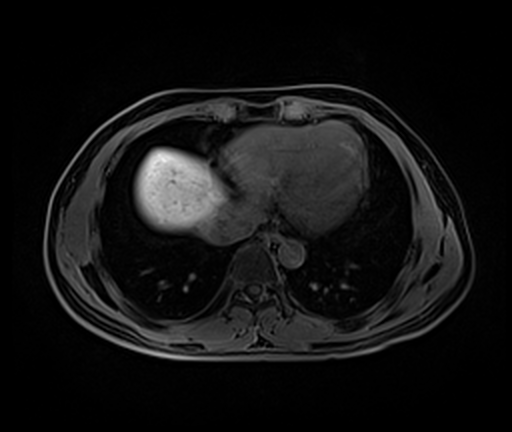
Gadoxetic acid (Gd-EOB-DTPA) enhanced liver MRI, hepatobiliary phase, axial slice.
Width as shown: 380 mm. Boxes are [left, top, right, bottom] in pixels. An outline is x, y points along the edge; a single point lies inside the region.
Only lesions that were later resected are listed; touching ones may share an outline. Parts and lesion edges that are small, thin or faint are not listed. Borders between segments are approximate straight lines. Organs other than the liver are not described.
{"segment 4": "(192, 173)", "segment 8": "(167, 203)"}
No lesion that was later resected is cut by this slice.